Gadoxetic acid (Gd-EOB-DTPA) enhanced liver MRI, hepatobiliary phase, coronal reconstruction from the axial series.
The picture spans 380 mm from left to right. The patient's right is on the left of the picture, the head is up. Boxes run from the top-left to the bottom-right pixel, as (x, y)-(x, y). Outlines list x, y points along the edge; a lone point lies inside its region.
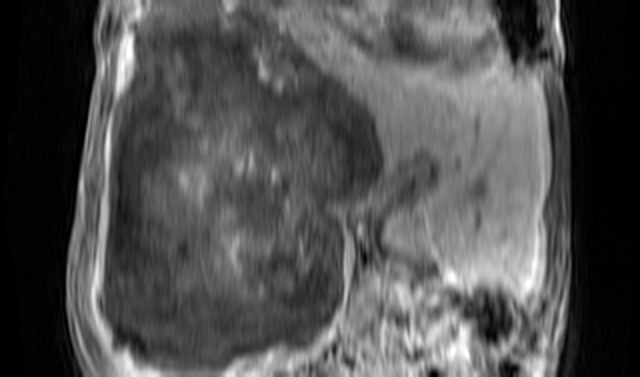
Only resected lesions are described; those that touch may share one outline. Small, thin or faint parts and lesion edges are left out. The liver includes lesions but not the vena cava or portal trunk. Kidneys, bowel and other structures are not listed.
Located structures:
- Liver: outline (126, 0) (305, 0) (355, 30) (357, 53) (393, 71) (488, 71) (528, 59) (543, 83) (555, 166) (545, 178) (547, 287) (537, 304) (500, 282) (451, 276) (418, 252) (412, 264) (387, 264) (398, 254) (372, 229) (357, 229) (349, 304) (302, 370) (118, 376) (92, 284) (100, 154) (116, 98) (108, 36) (122, 27)
- Focal liver lesion: box (94, 0)-(393, 376); measuring 244 mm on this slice